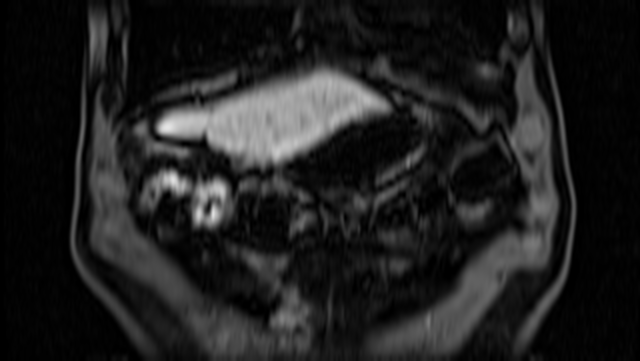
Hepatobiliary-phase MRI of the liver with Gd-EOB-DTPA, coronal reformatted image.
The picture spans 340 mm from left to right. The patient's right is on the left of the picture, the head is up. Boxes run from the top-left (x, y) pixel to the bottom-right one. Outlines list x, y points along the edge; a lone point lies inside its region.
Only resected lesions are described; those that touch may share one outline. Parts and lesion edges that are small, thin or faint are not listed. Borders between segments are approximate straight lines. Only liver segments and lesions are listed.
Segment II occupies outline 305,73 350,73 359,85 393,105 367,112 365,117 349,117 347,128 337,129 328,140 206,139 207,135 246,130 263,113 278,107 280,91. Segment III occupies outline 210,141 327,141 327,145 317,146 310,157 293,157 290,163 243,163 240,157 225,157 222,151 211,151. Segment IV occupies outline 251,85 287,88 279,91 279,105 263,112 246,129 201,134 198,140 169,140 158,128 168,108 178,102 218,107 233,90 248,90.